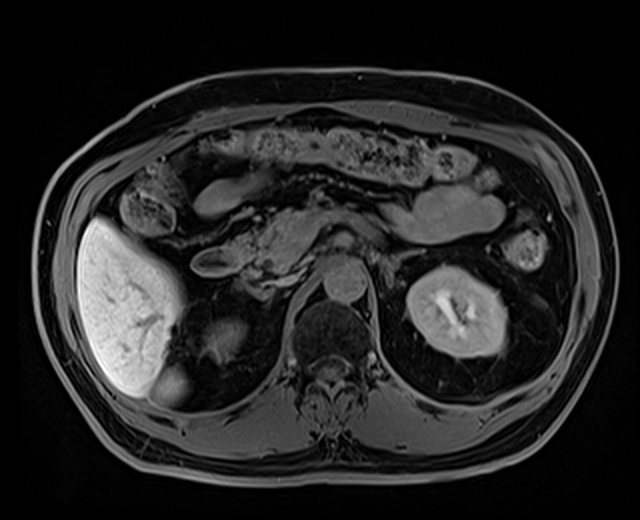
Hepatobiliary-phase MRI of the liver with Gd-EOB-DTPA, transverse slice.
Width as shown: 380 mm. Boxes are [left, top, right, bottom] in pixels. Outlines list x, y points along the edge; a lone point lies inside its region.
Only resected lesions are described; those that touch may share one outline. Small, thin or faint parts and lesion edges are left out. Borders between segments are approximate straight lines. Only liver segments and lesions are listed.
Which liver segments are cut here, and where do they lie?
Segment V is seen at [76, 220, 179, 345]. Segment VI is seen at outline 168,322 173,323 163,350 163,361 149,391 143,395 130,395 118,389 100,367 92,346 and point (171, 386).
No lesion that was later resected is cut by this slice.